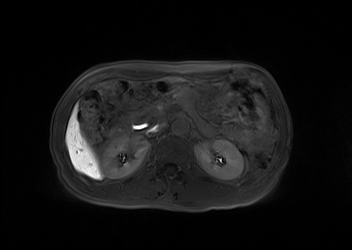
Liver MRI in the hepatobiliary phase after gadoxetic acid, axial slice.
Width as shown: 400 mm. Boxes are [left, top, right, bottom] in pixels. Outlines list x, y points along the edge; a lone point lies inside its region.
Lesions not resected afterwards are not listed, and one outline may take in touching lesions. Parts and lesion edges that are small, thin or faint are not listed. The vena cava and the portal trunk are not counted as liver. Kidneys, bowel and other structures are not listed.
{"liver": "outline 76,102 78,102 76,116 79,122 80,133 97,161 101,179 95,178 76,169 70,157 70,151 66,143 66,131", "right paraspinal muscle group": "(142, 187)", "left paraspinal muscle group": "(196, 190)"}
No resected lesion lies on this slice.